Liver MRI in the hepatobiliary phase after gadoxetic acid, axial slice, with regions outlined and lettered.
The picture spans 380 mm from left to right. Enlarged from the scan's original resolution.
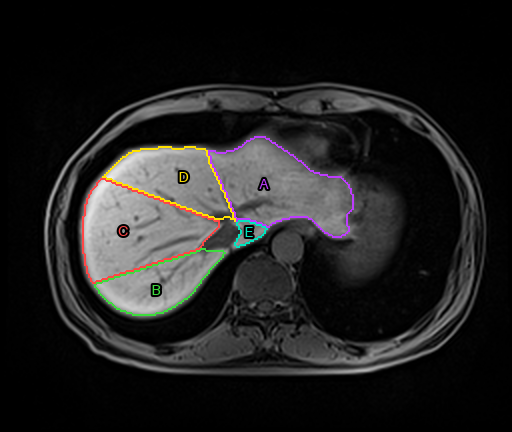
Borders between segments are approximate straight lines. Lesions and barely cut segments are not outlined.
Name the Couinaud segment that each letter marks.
A: segment II
B: segment VII
C: segment VIII
D: segment IV
E: segment I